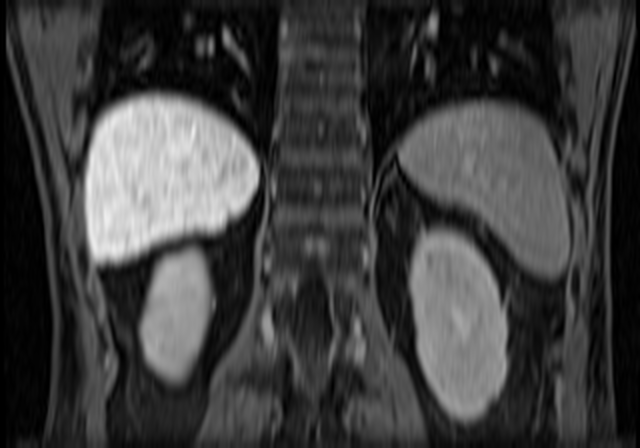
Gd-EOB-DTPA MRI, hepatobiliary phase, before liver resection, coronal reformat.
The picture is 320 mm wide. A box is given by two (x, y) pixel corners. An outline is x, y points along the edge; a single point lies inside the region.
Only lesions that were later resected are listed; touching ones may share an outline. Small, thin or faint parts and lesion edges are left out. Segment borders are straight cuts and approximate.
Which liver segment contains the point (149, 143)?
S7.
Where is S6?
Outline (86, 189) (253, 189) (253, 194) (240, 216) (227, 218) (222, 237) (181, 237) (178, 244) (159, 244) (156, 251) (143, 251) (132, 265) (95, 265) (86, 250).
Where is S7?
Outline (127, 98) (190, 98) (201, 112) (210, 112) (213, 119) (224, 119) (251, 148) (257, 187) (86, 188) (88, 155) (96, 127) (108, 117) (113, 105) (124, 105).
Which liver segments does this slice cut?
S6 and S7.